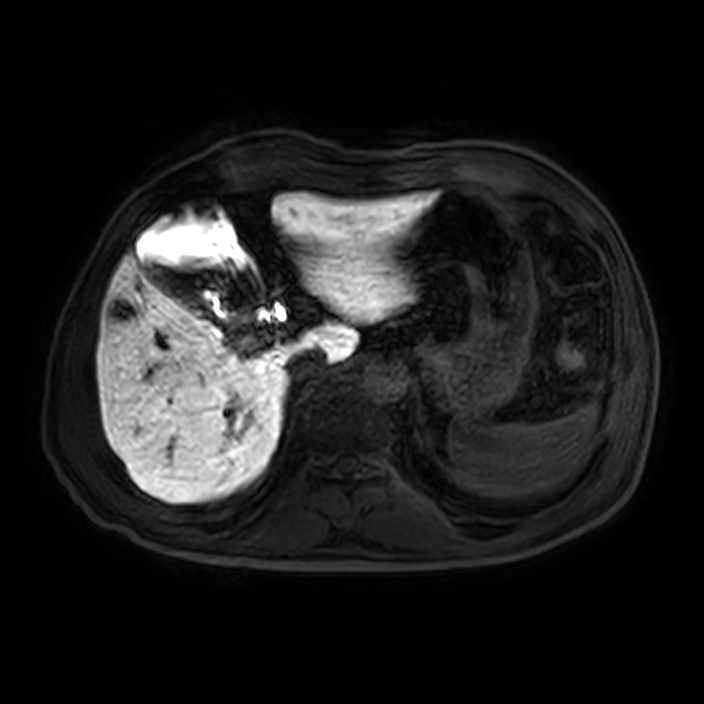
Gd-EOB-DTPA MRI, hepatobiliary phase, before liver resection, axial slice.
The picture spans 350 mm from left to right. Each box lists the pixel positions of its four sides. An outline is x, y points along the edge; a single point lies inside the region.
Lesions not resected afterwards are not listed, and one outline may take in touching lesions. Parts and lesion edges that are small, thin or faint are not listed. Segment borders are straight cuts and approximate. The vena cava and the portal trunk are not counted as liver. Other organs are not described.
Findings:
- Liver: outline (132, 248) (141, 281) (190, 318) (207, 322) (222, 338) (242, 348) (287, 350) (281, 364) (285, 387) (273, 451) (257, 475) (227, 493) (197, 501) (156, 497) (132, 479) (124, 460) (108, 441) (102, 421) (96, 356) (104, 306) (116, 274) and outline (286, 192) (307, 192) (332, 202) (431, 194) (431, 201) (389, 246) (393, 267) (403, 278) (409, 297) (373, 321) (350, 321) (316, 295) (304, 279) (304, 258) (308, 255) (304, 242) (288, 233) (272, 215) (274, 200) and outline (330, 322) (343, 322) (351, 326) (357, 332) (357, 345) (345, 359) (341, 361) (328, 361) (321, 349) (314, 349) (313, 347) (311, 349) (290, 351) (290, 348) (306, 332) (318, 326) (329, 324)
- Spleen: outline (588, 406) (597, 410) (597, 427) (583, 455) (559, 479) (535, 491) (488, 487) (450, 461) (448, 434) (458, 416) (482, 428) (490, 424) (543, 428)
- Focal liver lesion: outline (118, 296) (125, 296) (133, 302) (135, 306) (135, 315) (133, 319) (127, 323) (112, 323) (110, 325) (108, 323) (108, 304) (110, 300); located in segment V; longest diameter 16 mm here; darker than the surrounding parenchyma